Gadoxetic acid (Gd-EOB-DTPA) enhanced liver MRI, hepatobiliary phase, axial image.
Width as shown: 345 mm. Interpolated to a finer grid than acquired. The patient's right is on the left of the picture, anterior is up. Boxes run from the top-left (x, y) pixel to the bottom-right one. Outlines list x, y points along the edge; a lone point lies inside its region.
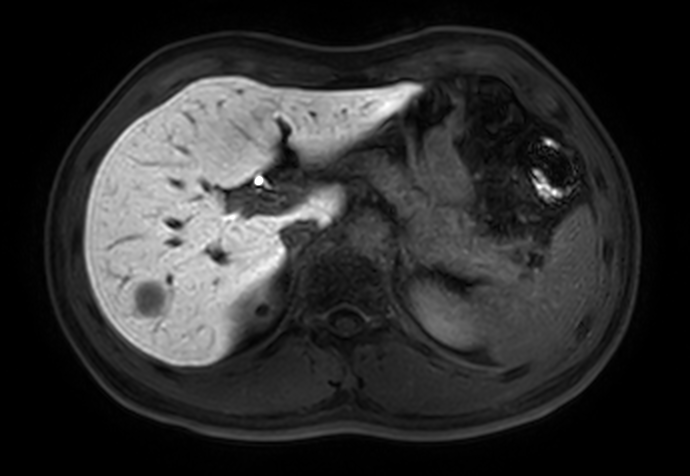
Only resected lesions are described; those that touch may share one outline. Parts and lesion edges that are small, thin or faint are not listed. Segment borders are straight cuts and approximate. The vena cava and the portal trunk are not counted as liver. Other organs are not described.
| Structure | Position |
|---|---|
| liver | outline 226,76 270,88 363,90 413,84 417,91 359,137 323,155 302,151 280,117 271,159 233,185 211,188 230,216 283,218 277,230 283,255 263,281 235,302 229,347 209,363 178,365 134,345 104,313 86,265 86,210 96,172 128,126 190,84 and box (288, 188) to (341, 223) |
| spleen | outline 580,208 591,214 593,279 579,313 549,347 540,347 527,359 502,361 486,341 480,325 478,294 495,290 503,296 533,278 550,255 558,226 |
| liver lesion | (136, 280) to (165, 317); lying in Couinaud segment VI; measuring 20 mm on this slice; hypointense to the surrounding liver |